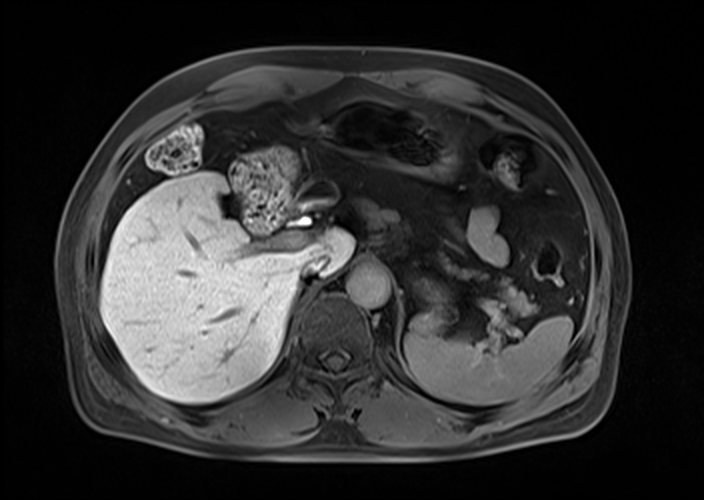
Liver MRI in the hepatobiliary phase after gadoxetic acid, transverse slice.
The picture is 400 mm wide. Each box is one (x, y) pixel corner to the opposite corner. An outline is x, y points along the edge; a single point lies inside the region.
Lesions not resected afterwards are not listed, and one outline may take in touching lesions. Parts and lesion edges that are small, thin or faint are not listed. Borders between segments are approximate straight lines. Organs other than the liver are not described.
Segment I (caudate lobe) lies at (339, 245). Segment V (right anterior section, inferior) lies at (175, 234). Segment VI (right posterior section, inferior) lies at (192, 343).
This slice passes through no resected lesion.